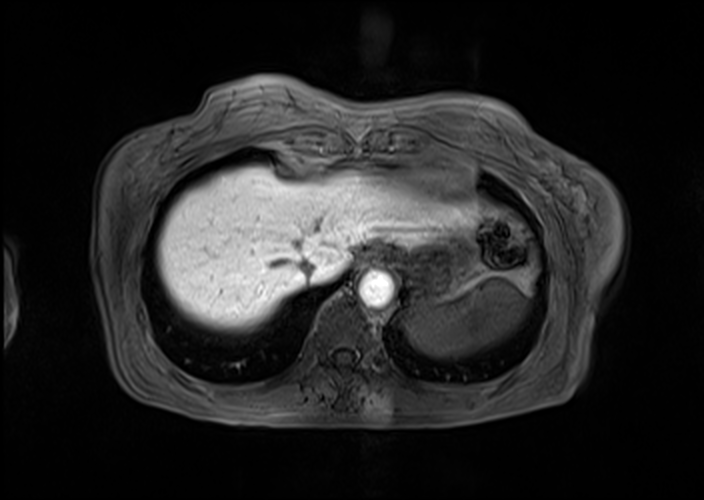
Hepatobiliary-phase MRI of the liver with Gd-EOB-DTPA, axial image.
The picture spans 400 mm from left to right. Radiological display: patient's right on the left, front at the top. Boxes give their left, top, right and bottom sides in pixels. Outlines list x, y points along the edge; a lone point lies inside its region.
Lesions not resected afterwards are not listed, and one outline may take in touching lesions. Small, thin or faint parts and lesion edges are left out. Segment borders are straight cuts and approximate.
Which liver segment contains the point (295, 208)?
Segment IV (left medial section).
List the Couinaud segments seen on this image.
Segments I, II, IV, VII and VIII.
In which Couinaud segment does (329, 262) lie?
Segment I (caudate lobe).
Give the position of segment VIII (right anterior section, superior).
Outline (226, 176) (311, 260) (311, 265) (162, 267) (162, 232) (172, 212) (188, 194).